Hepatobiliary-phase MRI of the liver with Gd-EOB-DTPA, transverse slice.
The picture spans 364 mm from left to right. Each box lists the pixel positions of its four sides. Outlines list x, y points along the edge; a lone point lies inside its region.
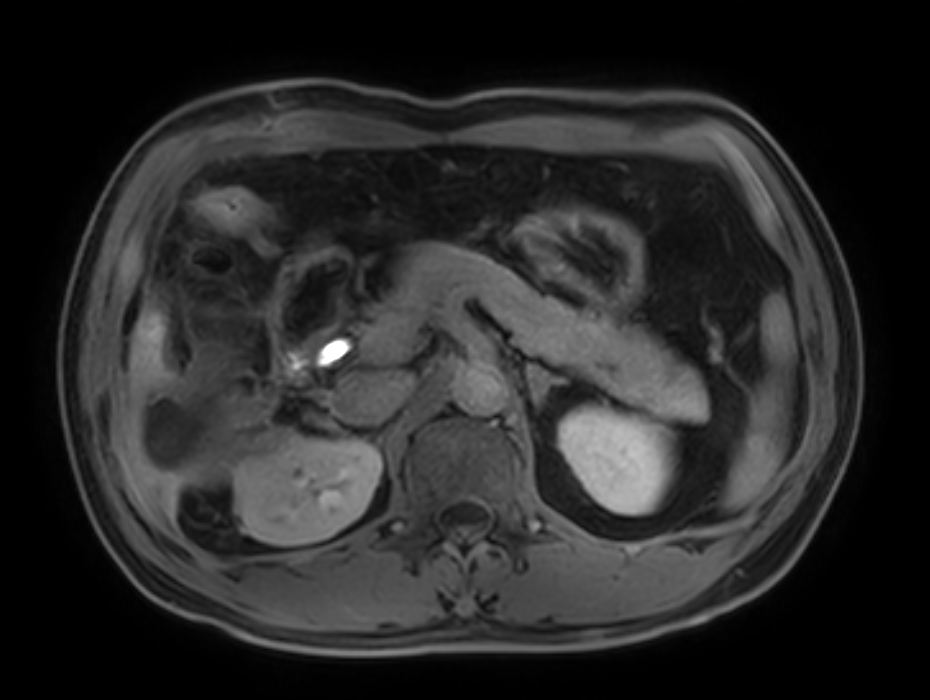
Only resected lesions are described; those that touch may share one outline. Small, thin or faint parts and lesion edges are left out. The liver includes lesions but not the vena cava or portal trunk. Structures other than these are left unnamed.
The liver is seen at (175, 421). The spleen lies at outline (771, 381) (785, 389) (785, 445) (760, 493) (723, 512) (717, 501) (740, 457) (755, 401) and box left=762, top=294, right=794, bottom=361. The right paraspinal muscle group occupies left=241, top=532, right=457, bottom=625. The left paraspinal muscle group is seen at left=475, top=542, right=701, bottom=623. The focal liver lesion is seen at left=142, top=394, right=211, bottom=471, 32 mm across on this slice, hypointense to the surrounding liver.